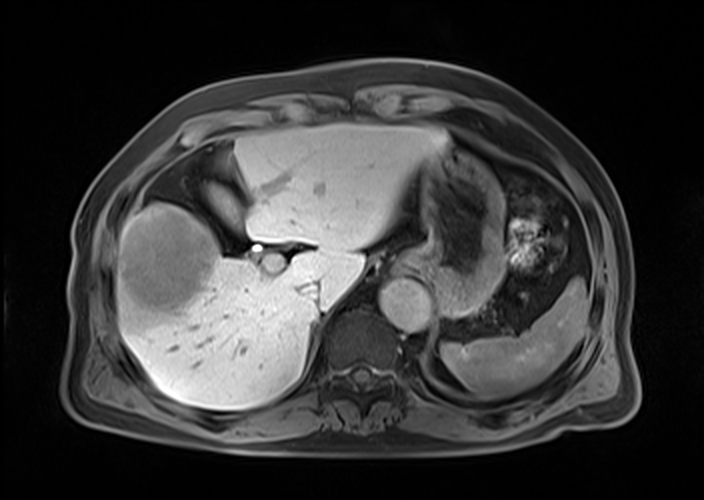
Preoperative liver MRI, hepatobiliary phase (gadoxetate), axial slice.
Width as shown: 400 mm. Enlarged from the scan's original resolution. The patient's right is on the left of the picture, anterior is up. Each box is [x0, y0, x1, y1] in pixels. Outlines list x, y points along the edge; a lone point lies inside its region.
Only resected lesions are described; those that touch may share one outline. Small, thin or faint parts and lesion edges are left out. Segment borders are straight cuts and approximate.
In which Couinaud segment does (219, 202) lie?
Segment IV (left medial section).
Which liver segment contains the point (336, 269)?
Segment I (caudate lobe).
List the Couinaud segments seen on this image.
Segments I, III, IV, V and VI.
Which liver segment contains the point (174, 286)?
Segment V (right anterior section, inferior).
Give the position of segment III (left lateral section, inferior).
Outline 322,124 431,126 449,134 449,145 435,157 420,159 403,180 383,233 355,249 314,247 309,241 268,241 252,199 254,192 248,191 242,168 232,155 234,140 244,132.
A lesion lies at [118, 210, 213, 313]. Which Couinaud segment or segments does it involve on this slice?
Segment V.
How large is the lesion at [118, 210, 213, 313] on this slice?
About 60 mm.
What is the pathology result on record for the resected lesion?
Hepatocellular carcinoma.